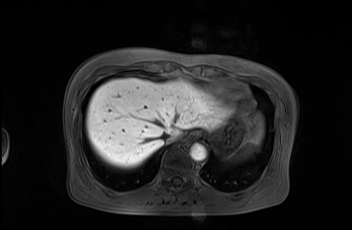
Gd-EOB-DTPA MRI, hepatobiliary phase, before liver resection, axial image.
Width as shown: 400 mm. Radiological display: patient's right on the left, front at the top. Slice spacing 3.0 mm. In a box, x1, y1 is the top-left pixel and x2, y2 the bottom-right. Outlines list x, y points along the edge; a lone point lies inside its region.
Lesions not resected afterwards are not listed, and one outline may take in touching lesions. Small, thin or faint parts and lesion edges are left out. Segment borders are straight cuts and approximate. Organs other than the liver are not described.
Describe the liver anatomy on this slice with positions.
Segment I: x1=165 y1=128 x2=182 y2=144. Segment II: x1=166 y1=81 x2=229 y2=131. Segment IV: outline 132,78 166,85 170,128 163,126 109,82 115,79. Segment VII lies at x1=89 y1=138 x2=163 y2=168. Segment VIII occupies outline 108,82 165,128 159,137 88,137 86,118 90,101 95,92.